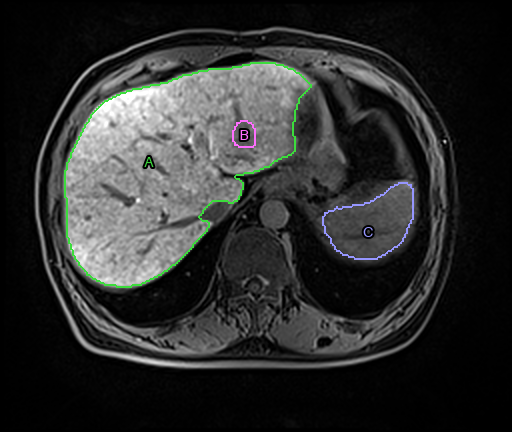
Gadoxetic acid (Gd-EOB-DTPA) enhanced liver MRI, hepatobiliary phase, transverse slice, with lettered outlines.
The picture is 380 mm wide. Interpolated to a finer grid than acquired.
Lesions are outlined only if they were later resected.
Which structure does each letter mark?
A: liver
B: liver lesion (later resected)
C: spleen